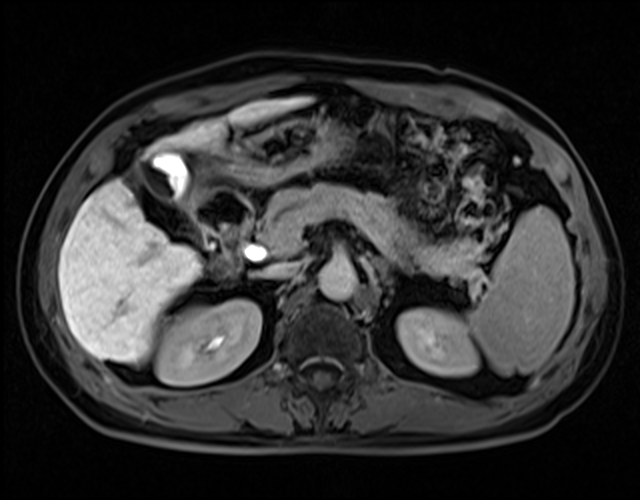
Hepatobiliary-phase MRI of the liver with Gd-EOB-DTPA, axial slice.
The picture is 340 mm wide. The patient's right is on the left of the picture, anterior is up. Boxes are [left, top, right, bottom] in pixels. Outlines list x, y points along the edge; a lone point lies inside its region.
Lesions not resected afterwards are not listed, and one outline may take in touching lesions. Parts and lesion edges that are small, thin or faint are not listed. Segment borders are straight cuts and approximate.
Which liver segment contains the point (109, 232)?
Segment V.
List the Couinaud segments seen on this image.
Segments III, IV, V and VI.
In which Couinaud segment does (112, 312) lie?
Segment VI.
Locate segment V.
Outline 112,180 121,180 127,186 146,222 161,230 172,244 185,246 195,254 199,262 197,271 60,269 60,252 78,210 96,190.
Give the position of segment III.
Outline 296,96 311,96 313,101 249,123 234,123 228,119 228,116 236,108 244,104 256,100 295,98.